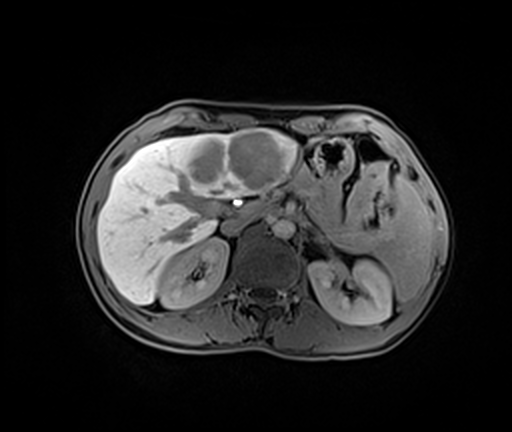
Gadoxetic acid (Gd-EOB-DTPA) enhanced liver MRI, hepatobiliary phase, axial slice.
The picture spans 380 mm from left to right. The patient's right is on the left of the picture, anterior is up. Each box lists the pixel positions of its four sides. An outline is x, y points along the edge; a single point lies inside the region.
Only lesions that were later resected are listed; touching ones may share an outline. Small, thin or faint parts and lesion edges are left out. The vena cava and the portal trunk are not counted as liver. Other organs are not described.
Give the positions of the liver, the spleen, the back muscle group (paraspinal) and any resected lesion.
The liver lies at outline (242, 132) (275, 132) (295, 144) (283, 179) (233, 197) (217, 189) (196, 195) (182, 183) (171, 199) (193, 215) (171, 237) (185, 242) (208, 220) (215, 227) (170, 255) (157, 276) (153, 299) (134, 303) (108, 275) (98, 245) (98, 220) (114, 176) (138, 150) (160, 140). The spleen lies at left=376, top=174, right=433, bottom=303. Right back muscle group (paraspinal): left=152, top=312, right=259, bottom=343. The left back muscle group (paraspinal) is seen at left=266, top=312, right=377, bottom=349. The focal liver lesion lies at left=188, top=132, right=287, bottom=189, measuring 76 mm on this slice, hypointense relative to the liver.